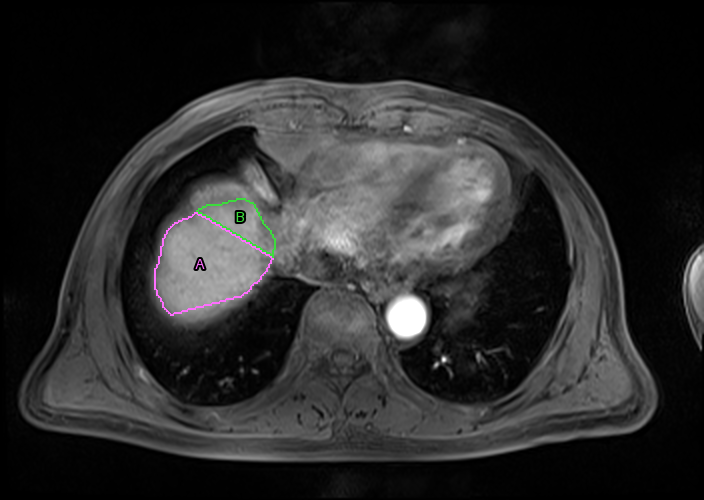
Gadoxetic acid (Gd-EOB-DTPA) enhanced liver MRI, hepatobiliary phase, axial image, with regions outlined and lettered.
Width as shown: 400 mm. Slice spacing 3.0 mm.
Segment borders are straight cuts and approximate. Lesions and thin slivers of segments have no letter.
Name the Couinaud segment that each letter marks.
A: Couinaud segment VIII
B: Couinaud segment IV